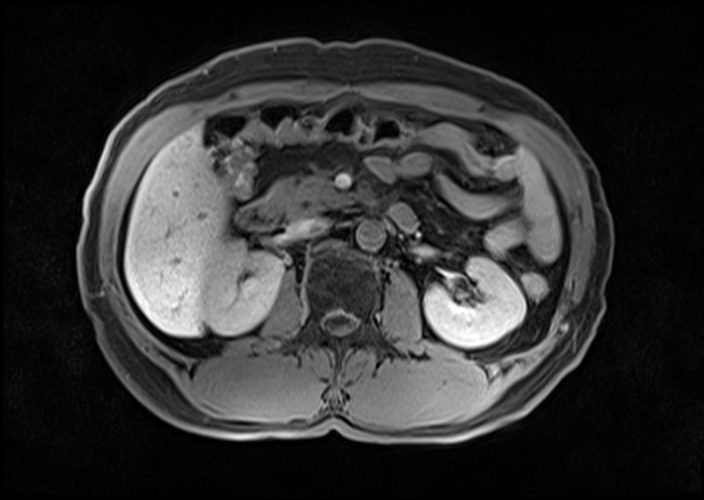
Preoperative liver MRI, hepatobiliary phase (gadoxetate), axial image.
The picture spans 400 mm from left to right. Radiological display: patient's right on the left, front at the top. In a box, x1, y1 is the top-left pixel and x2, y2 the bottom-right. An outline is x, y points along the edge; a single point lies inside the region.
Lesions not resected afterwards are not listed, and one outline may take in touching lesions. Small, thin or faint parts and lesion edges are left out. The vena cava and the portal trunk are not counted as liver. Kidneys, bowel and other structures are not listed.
Liver: x1=126 y1=120 x2=225 y2=335. The right paraspinal musculature is seen at x1=192 y1=350 x2=329 y2=417. The left paraspinal musculature lies at x1=344 y1=350 x2=487 y2=423.